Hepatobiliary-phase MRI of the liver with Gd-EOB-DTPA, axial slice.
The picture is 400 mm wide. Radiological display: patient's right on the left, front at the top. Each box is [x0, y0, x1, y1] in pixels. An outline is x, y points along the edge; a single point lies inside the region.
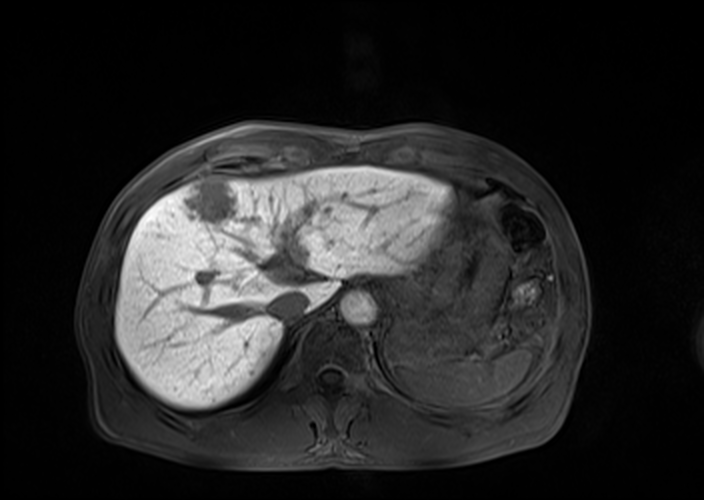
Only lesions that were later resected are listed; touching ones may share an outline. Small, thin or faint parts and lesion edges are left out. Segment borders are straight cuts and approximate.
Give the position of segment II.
Outline 362,166 415,174 443,186 445,203 441,219 425,251 409,267 395,273 358,271 339,279 326,277 306,265 298,245 292,176 326,168.
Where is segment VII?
Outline 118,306 152,310 265,308 265,315 281,324 281,337 265,367 243,391 213,405 186,407 160,397 134,373 116,339.
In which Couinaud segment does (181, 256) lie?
Segment VIII.
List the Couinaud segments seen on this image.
Segments I, II, IV, VII and VIII.
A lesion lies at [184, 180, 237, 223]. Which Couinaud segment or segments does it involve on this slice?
Segment IV, extending into segment VIII.
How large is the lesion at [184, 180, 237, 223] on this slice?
About 31 mm.